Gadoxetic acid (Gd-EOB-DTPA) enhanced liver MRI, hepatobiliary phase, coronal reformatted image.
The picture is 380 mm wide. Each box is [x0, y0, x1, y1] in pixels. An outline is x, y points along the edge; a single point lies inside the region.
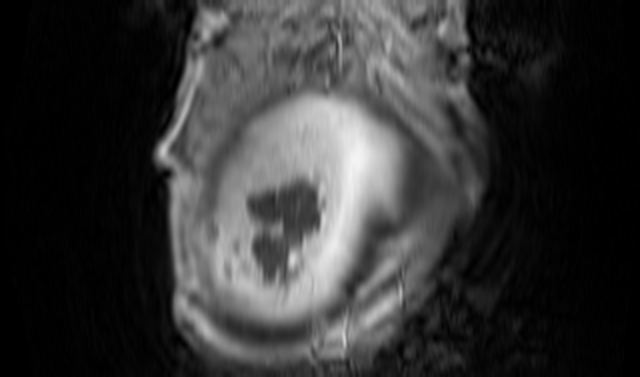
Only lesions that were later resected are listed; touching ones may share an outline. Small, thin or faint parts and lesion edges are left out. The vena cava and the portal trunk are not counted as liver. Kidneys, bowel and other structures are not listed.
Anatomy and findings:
- Liver: [200, 94, 401, 323]
- Focal liver lesion: [200, 224, 221, 241] and [246, 183, 325, 288]; measuring 70 mm on this slice (largest piece); hypointense relative to the liver